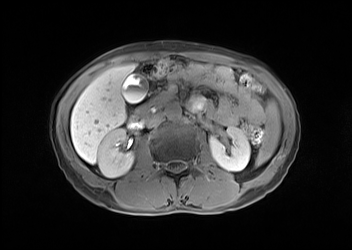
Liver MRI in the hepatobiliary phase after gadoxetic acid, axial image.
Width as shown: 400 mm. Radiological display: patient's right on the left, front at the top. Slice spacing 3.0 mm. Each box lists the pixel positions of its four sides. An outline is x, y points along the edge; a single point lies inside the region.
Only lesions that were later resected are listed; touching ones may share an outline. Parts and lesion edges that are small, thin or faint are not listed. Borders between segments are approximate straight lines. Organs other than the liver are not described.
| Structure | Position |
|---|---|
| S4 | outline (124, 64) (133, 64) (133, 65) (135, 66) (136, 67) (134, 68) (132, 70) (131, 70) (130, 72) (128, 73) (128, 74) (127, 74) (126, 72) (123, 69) (123, 68) (121, 66) (121, 65) (123, 65) |
| S5 | outline (114, 66) (120, 66) (126, 74) (120, 88) (120, 94) (125, 105) (126, 119) (117, 126) (72, 137) (71, 115) (80, 95) (103, 71) |
| S6 | outline (118, 126) (119, 126) (105, 133) (102, 139) (98, 143) (96, 147) (96, 162) (94, 164) (91, 164) (87, 160) (83, 159) (77, 152) (72, 138) |
This slice passes through no resected lesion.